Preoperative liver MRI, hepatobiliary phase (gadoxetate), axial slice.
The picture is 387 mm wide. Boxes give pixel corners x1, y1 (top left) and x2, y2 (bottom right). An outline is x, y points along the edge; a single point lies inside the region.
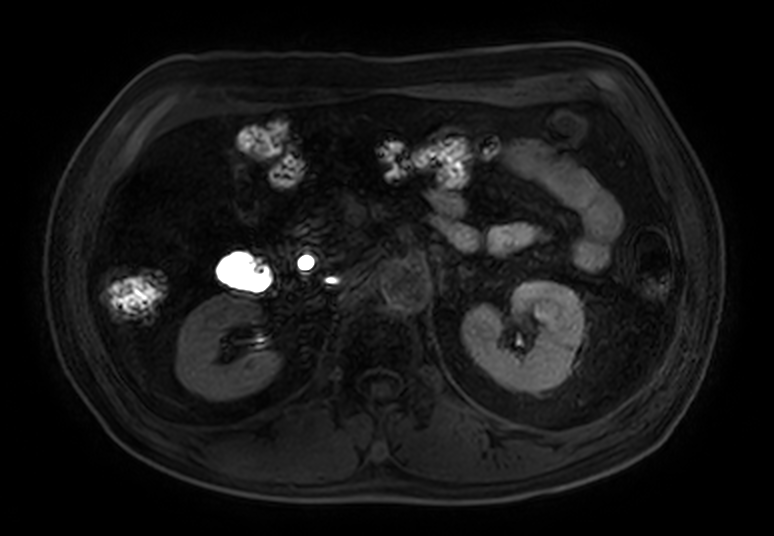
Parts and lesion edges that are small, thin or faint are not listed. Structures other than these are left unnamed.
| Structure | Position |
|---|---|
| right paraspinal muscle group | outline 314,410 331,414 334,426 341,426 356,414 369,418 373,426 371,439 363,451 355,454 357,461 351,473 317,479 236,473 208,457 212,444 228,436 |
| left paraspinal muscle group | outline 430,396 445,396 456,406 475,410 494,430 547,446 555,455 549,463 521,473 442,475 416,471 398,455 386,433 386,424 394,414 405,416 |